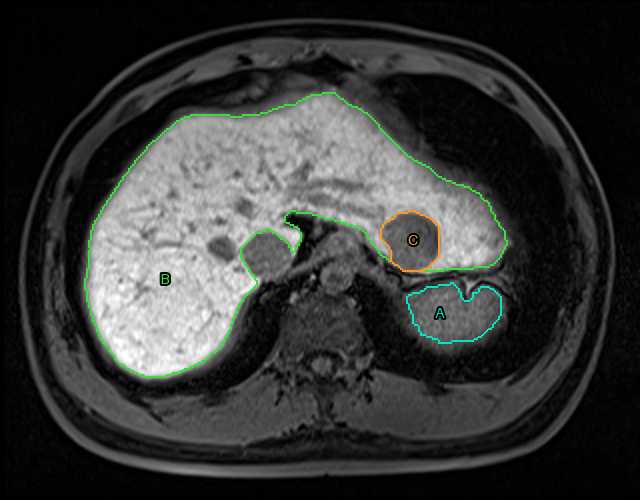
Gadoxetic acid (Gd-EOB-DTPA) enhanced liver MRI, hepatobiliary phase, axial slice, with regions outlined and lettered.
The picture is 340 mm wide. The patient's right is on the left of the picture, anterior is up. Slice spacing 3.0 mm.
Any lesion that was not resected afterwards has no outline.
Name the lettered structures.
A: spleen
B: liver
C: liver lesion (later resected)